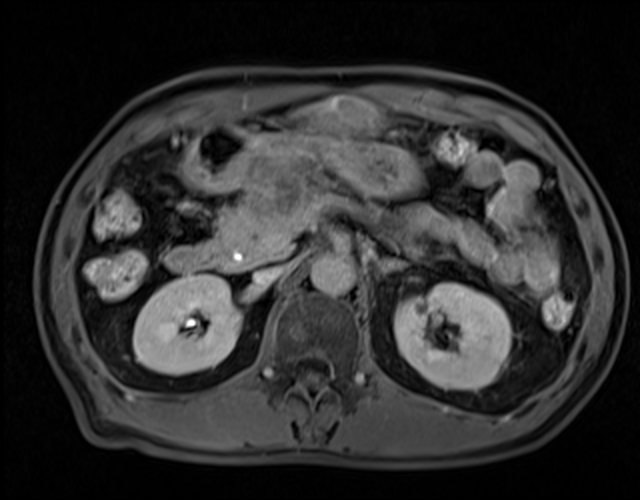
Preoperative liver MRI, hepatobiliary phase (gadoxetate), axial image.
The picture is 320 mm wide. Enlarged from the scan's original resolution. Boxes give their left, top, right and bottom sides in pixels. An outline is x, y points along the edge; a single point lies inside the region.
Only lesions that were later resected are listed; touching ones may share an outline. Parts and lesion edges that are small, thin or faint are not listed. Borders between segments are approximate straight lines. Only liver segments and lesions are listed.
Segment III lies at (284, 181). The focal liver lesion lies at outline (338, 92) (377, 104) (385, 118) (383, 129) (369, 139) (331, 138) (317, 160) (319, 189) (299, 219) (291, 223) (254, 219) (244, 205) (248, 170) (268, 146) (278, 143) (284, 124), located in segment III, 85 mm across on this slice.